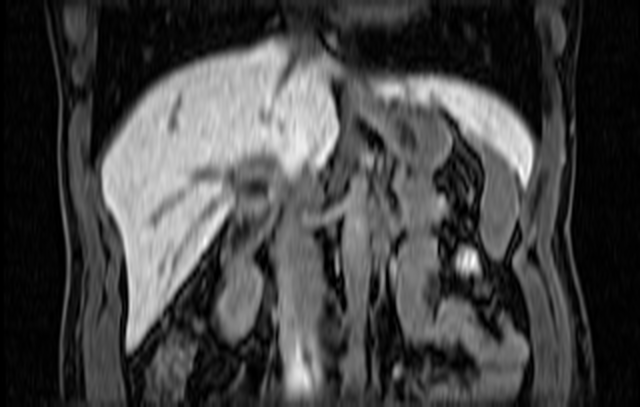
Gd-EOB-DTPA MRI, hepatobiliary phase, before liver resection, coronal reformatted image.
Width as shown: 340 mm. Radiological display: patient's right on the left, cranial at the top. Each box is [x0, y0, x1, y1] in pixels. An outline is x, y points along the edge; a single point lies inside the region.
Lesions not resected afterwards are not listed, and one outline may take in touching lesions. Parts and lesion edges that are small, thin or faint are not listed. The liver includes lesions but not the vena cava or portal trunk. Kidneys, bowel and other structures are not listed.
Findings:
- Liver: outline 255,45 278,45 286,73 306,68 309,62 329,63 337,139 318,169 309,169 307,164 304,169 285,169 274,152 263,152 260,157 239,157 221,171 223,181 233,182 233,207 128,349 126,250 102,185 112,142 159,79 177,68 188,68 200,57 252,51 and outline 383,79 460,79 463,85 480,85 482,90 490,90 509,113 517,114 523,125 531,148 531,168 525,185 518,173 520,165 511,163 506,152 501,152 484,135 477,135 448,106 441,106 438,101 399,101 396,95 383,95 378,89
- Spleen: outline 471,136 482,136 487,147 494,147 501,158 509,159 509,168 513,171 513,224 500,259 490,258 484,241 482,216 486,213 488,176 478,151 480,142 471,140
No resected lesion lies on this slice.